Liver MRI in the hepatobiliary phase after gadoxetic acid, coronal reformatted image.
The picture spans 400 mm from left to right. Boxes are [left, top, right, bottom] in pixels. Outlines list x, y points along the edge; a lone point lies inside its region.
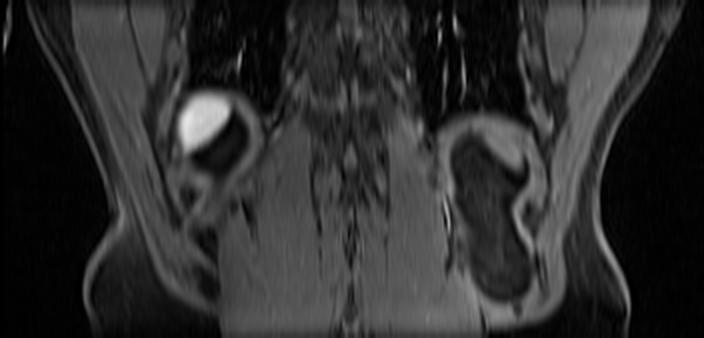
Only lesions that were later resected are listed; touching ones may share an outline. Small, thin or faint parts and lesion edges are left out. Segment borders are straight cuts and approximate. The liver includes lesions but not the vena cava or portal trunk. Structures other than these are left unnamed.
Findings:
- Liver: outline 199,95 220,95 231,109 227,120 221,122 204,147 183,152 182,138 176,135 176,122 188,101 196,100
No lesion that was later resected is cut by this slice.